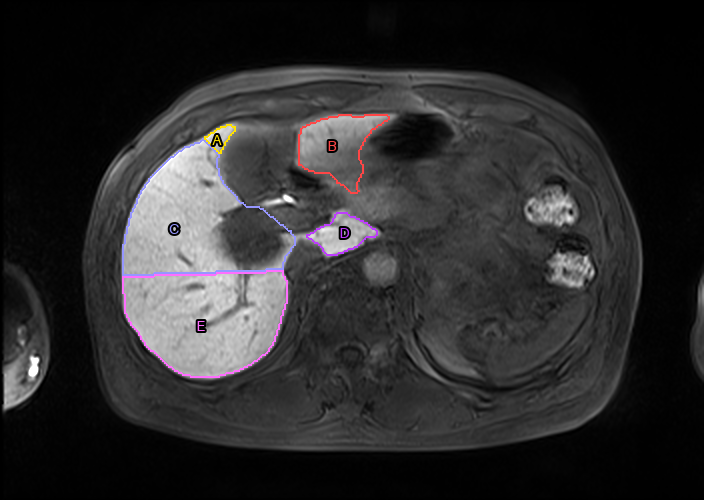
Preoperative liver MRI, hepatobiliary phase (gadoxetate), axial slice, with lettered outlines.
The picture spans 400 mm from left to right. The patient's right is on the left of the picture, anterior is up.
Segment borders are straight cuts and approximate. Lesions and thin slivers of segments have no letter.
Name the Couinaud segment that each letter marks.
A: segment IV (left medial section)
B: segment III (left lateral section, inferior)
C: segment V (right anterior section, inferior)
D: segment I (caudate lobe)
E: segment VI (right posterior section, inferior)